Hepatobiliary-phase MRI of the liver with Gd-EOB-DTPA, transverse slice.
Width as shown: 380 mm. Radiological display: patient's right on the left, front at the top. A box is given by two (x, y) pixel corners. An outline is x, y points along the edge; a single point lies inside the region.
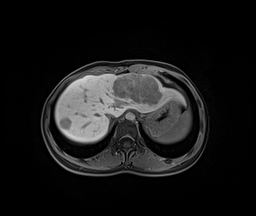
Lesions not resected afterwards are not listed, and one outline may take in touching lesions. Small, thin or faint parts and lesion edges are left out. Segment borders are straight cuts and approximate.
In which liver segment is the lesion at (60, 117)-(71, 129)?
Couinaud segment VII.
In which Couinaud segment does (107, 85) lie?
Couinaud segment IV.
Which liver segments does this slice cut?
Couinaud segments I, II, IV, VII and VIII.
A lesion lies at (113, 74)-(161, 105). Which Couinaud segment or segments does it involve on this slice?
Couinaud segment II.
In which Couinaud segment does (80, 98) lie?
Couinaud segment VIII.